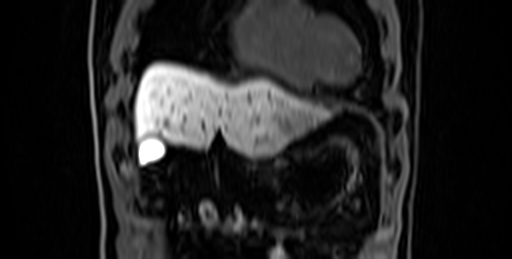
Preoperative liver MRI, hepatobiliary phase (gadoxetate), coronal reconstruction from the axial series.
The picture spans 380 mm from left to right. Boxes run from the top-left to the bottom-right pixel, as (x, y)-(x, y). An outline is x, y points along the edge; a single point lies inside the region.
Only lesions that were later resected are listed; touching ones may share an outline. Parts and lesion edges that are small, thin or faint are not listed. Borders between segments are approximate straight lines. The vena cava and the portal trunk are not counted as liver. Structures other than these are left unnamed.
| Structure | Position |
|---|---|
| liver | (136, 61)-(331, 161) |
No resected lesion lies on this slice.